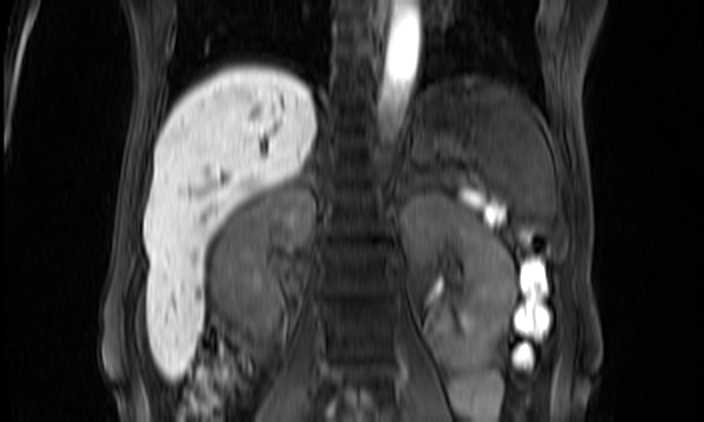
Preoperative liver MRI, hepatobiliary phase (gadoxetate), coronal reformatted image.
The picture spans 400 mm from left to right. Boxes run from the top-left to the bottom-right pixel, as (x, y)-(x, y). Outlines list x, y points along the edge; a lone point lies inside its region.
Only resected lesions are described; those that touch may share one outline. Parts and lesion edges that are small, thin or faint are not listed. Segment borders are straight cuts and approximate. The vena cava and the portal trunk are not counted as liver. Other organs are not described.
The liver is seen at outline (235, 63) (270, 63) (273, 69) (291, 69) (302, 79) (313, 106) (313, 141) (298, 173) (281, 178) (258, 194) (247, 194) (221, 222) (205, 254) (203, 330) (183, 373) (172, 383) (154, 362) (146, 325) (150, 259) (144, 246) (142, 217) (156, 172) (156, 143) (174, 101) (199, 79) (206, 79) (216, 69) (232, 69). The spleen occupies (474, 90)-(553, 215).
No resected lesion lies on this slice.